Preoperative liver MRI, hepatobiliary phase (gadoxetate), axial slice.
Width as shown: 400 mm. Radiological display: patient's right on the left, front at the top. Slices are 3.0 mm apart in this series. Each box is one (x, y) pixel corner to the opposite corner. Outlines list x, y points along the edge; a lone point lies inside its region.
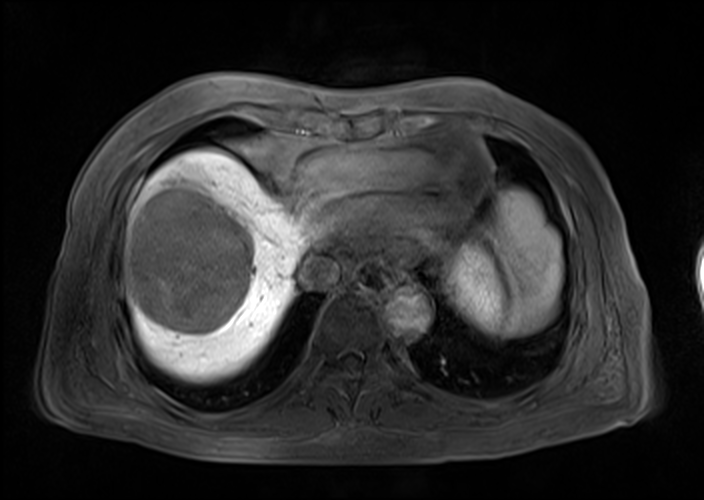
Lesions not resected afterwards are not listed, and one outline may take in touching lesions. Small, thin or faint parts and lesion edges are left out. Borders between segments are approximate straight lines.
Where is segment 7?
Outline 288,280 293,280 291,299 283,306 261,347 235,371 209,379 194,379 170,371 144,355 134,322.
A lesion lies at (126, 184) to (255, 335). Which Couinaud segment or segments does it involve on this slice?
Segment 8 with extension into segment 7.
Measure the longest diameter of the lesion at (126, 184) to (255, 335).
About 89 mm.
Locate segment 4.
Outline 196,152 219,154 241,164 261,191 299,228 301,247 297,251 292,249 160,173 178,158.
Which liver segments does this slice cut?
Segments 2, 4, 7 and 8.
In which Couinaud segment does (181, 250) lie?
Segment 8.
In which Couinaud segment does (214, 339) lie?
Segment 7.
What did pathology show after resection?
Hepatocellular carcinoma.